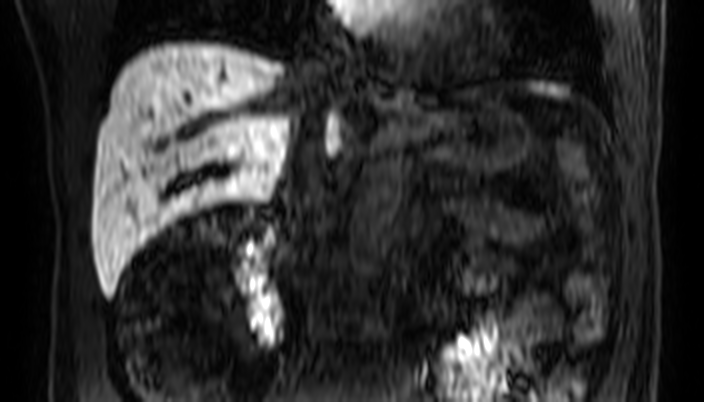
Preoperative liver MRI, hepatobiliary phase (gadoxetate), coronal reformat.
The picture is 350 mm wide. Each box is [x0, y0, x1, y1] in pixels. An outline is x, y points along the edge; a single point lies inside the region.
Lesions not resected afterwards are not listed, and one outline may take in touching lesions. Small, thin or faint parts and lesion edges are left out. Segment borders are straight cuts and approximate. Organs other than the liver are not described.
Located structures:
- Segment I (caudate lobe): outline 330,117 337,117 339,121 341,147 338,152 329,152 326,147 326,129
- Segment V (right anterior section, inferior): outline 102,133 287,135 270,196 264,200 191,204 189,215 175,222 189,227 155,228 147,244 121,266 115,288 108,296 102,288 92,244 94,178
- Segment VIII (right anterior section, superior): outline 175,40 226,44 274,64 277,87 273,99 289,121 287,132 102,132 112,93 126,65 149,48 173,44
No resected lesion lies on this slice.